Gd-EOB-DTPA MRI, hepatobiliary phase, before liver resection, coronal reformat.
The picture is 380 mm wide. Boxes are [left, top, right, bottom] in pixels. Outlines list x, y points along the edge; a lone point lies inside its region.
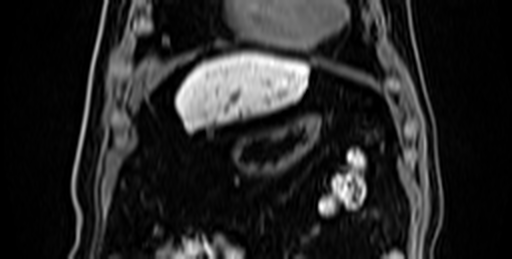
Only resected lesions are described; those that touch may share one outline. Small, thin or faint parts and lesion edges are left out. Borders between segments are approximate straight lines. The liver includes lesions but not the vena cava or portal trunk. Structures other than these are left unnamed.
The liver is seen at [172, 49, 311, 137].
No lesion that was later resected is cut by this slice.